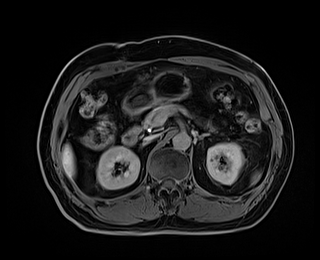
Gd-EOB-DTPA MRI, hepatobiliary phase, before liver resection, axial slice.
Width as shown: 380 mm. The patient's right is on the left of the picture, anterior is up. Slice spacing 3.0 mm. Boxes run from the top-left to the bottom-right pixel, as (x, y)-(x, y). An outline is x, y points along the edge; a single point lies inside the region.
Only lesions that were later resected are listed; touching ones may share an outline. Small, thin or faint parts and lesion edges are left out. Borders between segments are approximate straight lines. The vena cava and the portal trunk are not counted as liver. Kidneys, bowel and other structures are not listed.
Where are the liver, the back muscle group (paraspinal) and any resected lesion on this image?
Liver: (63, 146)-(73, 176). The right back muscle group (paraspinal) is seen at (97, 195)-(165, 223). The left back muscle group (paraspinal) lies at (174, 194)-(242, 220).
No resected lesion lies on this slice.